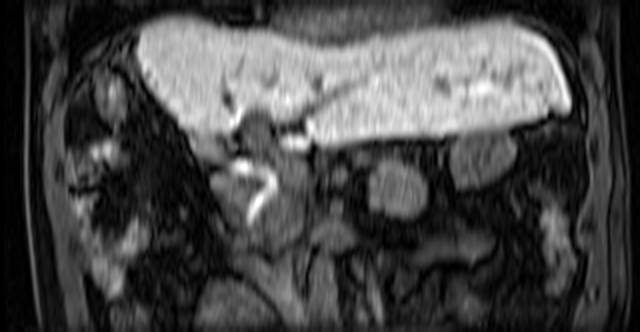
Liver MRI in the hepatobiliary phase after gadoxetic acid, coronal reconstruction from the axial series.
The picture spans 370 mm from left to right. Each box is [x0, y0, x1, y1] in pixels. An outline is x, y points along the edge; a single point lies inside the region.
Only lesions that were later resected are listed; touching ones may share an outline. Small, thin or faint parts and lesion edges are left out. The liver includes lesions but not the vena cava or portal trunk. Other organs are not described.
The liver is seen at outline 177,10 231,31 274,31 309,47 348,47 391,31 448,31 513,16 551,48 569,107 548,104 536,118 444,134 369,134 338,144 311,139 304,155 287,155 288,136 308,133 306,113 253,108 226,134 203,134 180,123 154,92 138,55 140,32.
No resected lesion lies on this slice.